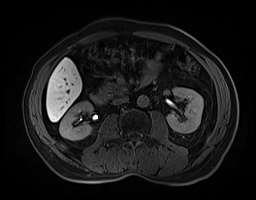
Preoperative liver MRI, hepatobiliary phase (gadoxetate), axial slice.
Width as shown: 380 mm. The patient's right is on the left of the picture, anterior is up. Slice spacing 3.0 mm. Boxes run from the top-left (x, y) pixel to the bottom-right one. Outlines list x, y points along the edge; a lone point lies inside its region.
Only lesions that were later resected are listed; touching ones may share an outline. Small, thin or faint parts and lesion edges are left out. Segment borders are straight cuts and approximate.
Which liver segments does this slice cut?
Segments V and VI.
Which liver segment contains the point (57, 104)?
Segment VI.
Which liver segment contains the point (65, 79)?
Segment V.